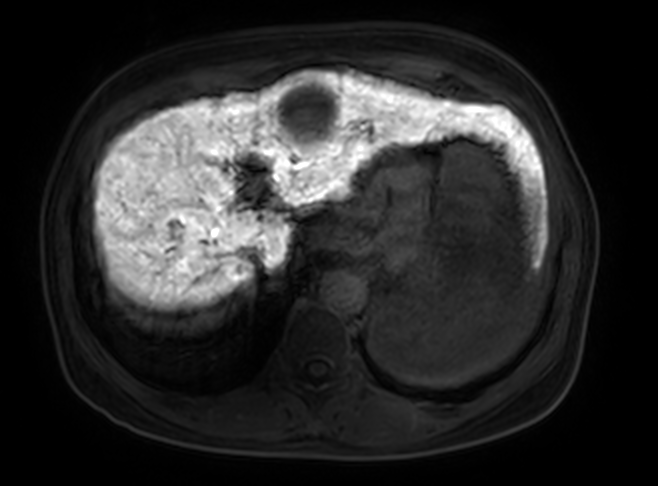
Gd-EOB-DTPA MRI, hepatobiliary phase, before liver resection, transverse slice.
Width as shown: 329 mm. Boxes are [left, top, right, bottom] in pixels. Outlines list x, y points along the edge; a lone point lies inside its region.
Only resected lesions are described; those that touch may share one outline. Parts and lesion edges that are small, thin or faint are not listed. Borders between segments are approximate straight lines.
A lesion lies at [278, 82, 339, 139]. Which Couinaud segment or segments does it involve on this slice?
Segment II.
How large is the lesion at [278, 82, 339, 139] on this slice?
About 31 mm.
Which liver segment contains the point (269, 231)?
Segment I (caudate lobe).
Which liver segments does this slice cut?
Segments I, II, IV, VII and VIII.
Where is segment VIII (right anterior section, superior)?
Outline 118,138 245,226 247,247 231,255 108,275 94,237 92,176 104,152.
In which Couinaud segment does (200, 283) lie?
Segment VII (right posterior section, superior).
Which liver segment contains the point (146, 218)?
Segment VIII (right anterior section, superior).